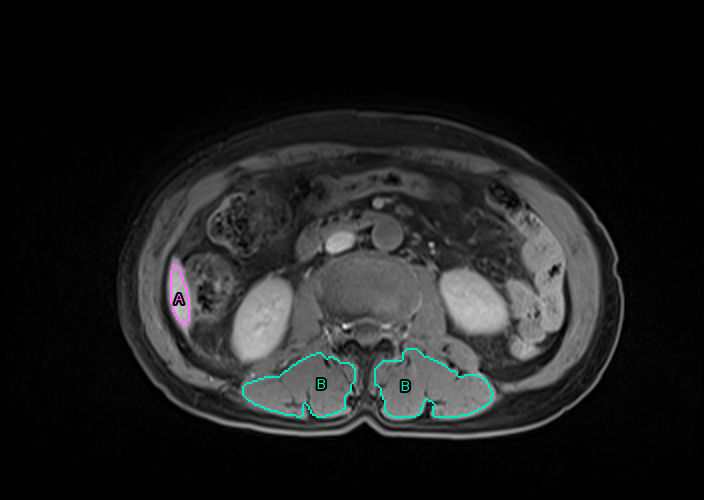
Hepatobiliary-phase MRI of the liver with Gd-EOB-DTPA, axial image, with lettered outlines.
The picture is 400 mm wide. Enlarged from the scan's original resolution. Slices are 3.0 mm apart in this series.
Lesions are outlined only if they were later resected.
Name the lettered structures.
A: liver
B: paraspinal muscle group (erector spinae)